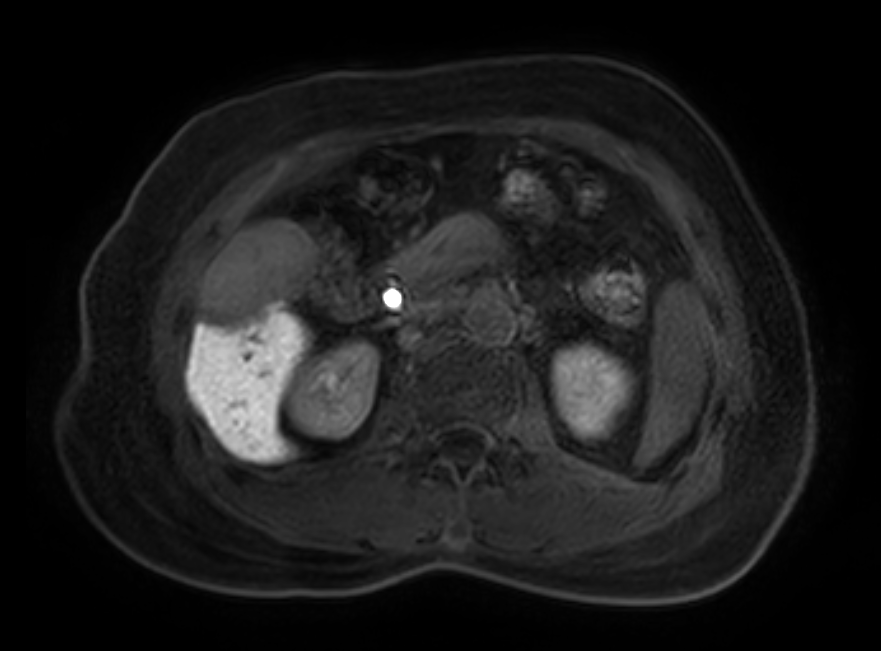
Hepatobiliary-phase MRI of the liver with Gd-EOB-DTPA, axial slice.
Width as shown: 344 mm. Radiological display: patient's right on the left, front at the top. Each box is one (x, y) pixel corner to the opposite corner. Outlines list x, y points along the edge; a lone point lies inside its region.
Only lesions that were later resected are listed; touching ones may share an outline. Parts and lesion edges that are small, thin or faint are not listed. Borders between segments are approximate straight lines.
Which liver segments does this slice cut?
Segments V and VI.
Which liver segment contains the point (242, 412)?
Segment VI.
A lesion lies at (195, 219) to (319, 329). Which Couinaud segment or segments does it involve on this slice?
Segment V.
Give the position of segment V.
Outline 266,219 295,222 318,250 319,266 310,286 294,301 280,303 303,322 306,342 290,367 189,387 198,318 195,297 202,277 234,231.
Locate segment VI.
Outline 288,368 275,411 284,452 272,460 253,460 230,450 189,389.